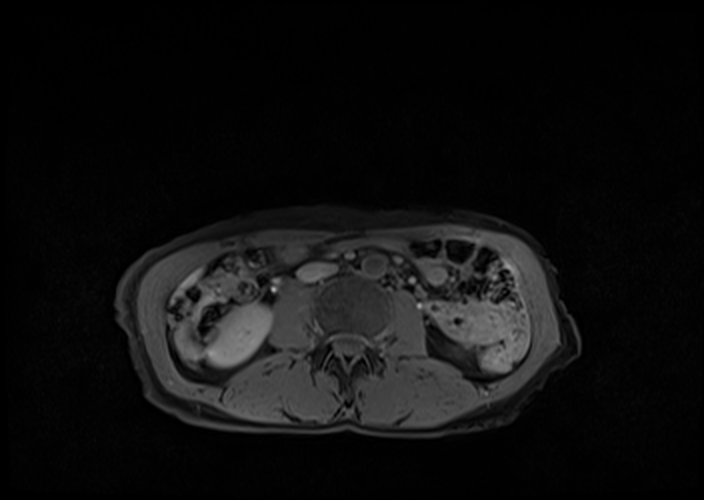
Gd-EOB-DTPA MRI, hepatobiliary phase, before liver resection, transverse slice.
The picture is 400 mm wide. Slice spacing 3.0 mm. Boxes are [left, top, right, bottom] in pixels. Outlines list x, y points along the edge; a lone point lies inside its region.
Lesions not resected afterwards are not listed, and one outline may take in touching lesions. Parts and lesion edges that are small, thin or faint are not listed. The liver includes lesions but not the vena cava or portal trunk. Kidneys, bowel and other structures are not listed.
The right paraspinal musculature lies at outline 294,366 305,366 310,380 316,374 335,376 335,411 329,417 319,421 300,419 293,413 280,413 279,417 250,417 234,413 224,405 222,394 232,384 278,370 291,370. The left paraspinal musculature occupies outline 386,374 467,380 475,388 475,401 469,407 435,421 364,421 358,411 360,394 356,384 368,378 381,380.
No lesion that was later resected is cut by this slice.